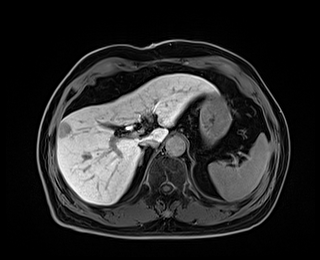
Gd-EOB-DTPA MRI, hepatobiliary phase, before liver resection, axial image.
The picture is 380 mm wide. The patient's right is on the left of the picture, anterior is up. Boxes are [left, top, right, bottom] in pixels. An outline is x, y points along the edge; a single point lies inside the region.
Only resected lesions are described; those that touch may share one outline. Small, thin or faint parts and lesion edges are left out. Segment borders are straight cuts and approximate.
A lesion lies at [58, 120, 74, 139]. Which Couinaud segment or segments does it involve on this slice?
Segment V.
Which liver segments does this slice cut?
Segments I, III, IV, V and VI.
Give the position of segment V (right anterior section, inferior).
Outline 90,106 100,106 102,108 112,122 112,123 110,122 105,125 112,130 113,135 117,139 137,139 138,141 57,156 57,132 60,122 69,114.
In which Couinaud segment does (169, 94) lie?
Segment III (left lateral section, inferior).
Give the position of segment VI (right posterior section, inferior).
Outline 137,142 138,142 137,146 140,150 140,153 136,161 131,179 121,195 110,204 98,204 83,199 67,182 58,163 58,157.
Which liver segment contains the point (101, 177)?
Segment VI (right posterior section, inferior).
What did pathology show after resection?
Hepatocellular carcinoma.